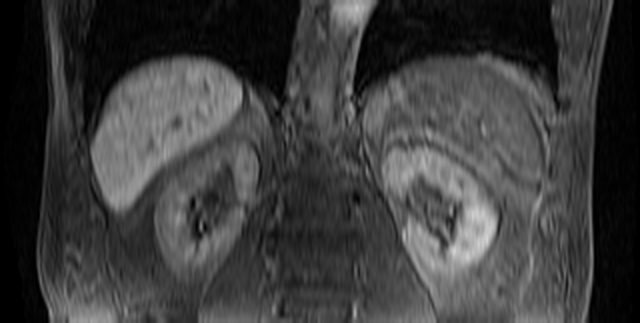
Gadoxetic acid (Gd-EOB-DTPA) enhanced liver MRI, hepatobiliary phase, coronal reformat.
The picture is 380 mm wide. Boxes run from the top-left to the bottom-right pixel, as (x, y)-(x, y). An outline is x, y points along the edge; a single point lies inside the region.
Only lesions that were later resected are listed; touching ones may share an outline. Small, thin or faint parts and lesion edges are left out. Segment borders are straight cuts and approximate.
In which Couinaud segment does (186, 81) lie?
Segment VII.
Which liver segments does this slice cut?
Segments VI and VII.
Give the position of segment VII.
(110, 56)-(241, 105).